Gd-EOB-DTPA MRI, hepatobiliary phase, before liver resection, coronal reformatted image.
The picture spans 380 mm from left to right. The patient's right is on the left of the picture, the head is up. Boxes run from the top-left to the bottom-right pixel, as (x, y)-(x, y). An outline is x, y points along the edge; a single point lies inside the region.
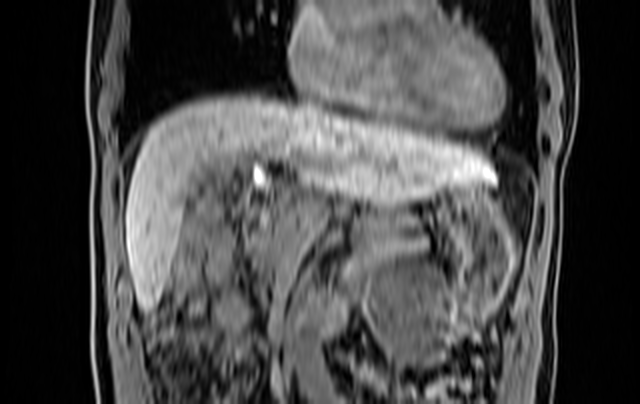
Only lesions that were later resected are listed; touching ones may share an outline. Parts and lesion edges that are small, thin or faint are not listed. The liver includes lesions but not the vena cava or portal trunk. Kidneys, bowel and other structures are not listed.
Anatomy and findings:
- Liver: outline (197, 101) (282, 101) (334, 111) (347, 121) (408, 121) (442, 131) (440, 141) (483, 152) (497, 185) (451, 181) (396, 211) (365, 211) (364, 196) (305, 191) (295, 161) (205, 171) (187, 183) (161, 296) (152, 312) (143, 312) (126, 251) (132, 167) (150, 127)
No resected lesion lies on this slice.